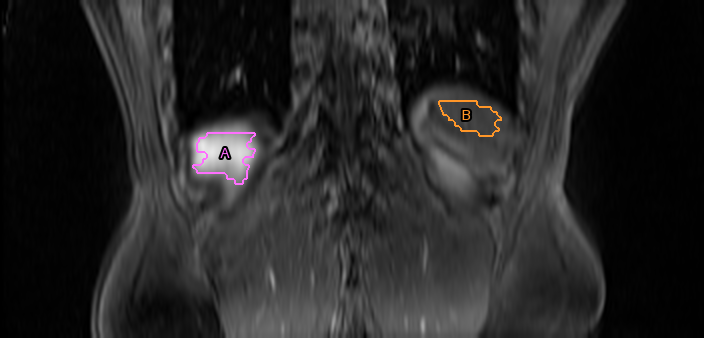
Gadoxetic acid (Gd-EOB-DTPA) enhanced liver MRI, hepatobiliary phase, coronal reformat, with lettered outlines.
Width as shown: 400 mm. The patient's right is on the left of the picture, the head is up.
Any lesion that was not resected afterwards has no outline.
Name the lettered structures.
A: liver
B: spleen